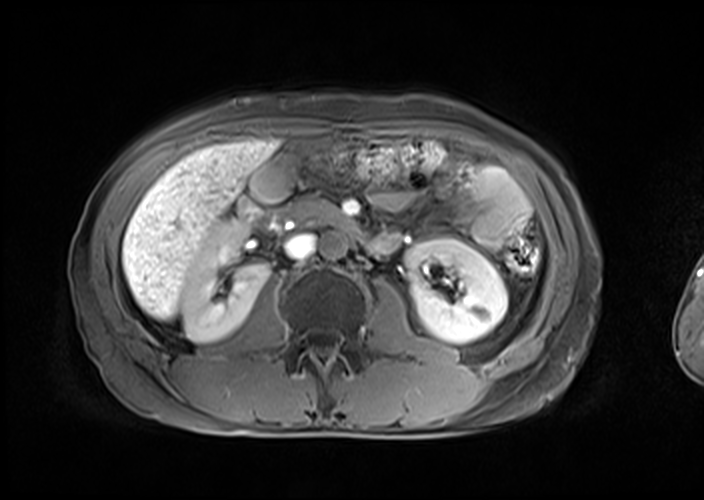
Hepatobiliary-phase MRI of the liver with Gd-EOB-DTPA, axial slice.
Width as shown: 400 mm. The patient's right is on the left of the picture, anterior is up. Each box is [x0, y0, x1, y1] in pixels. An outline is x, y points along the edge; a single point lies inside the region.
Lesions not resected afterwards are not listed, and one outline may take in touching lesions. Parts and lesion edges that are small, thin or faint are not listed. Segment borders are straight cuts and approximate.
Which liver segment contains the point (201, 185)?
S5.
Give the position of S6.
Outline 138,214 213,218 183,272 179,313 171,319 152,317 132,295 122,273 122,240 130,218.
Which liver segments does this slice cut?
S5 and S6.
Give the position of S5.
Outline 242,140 281,140 283,145 249,174 245,185 235,192 217,217 134,213 156,180 182,158 204,146.